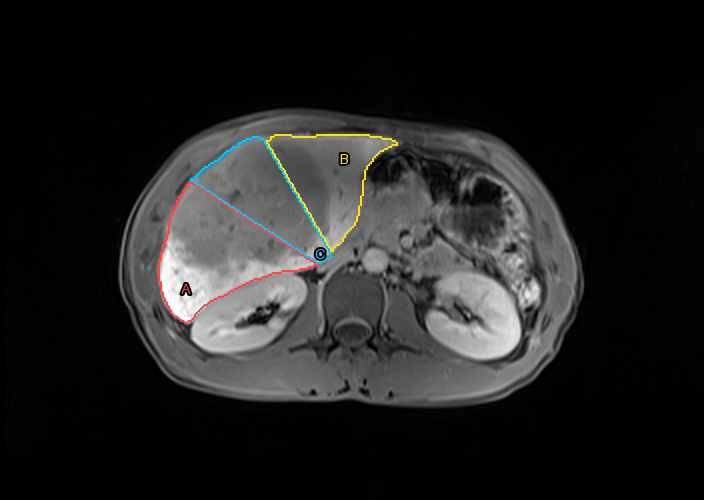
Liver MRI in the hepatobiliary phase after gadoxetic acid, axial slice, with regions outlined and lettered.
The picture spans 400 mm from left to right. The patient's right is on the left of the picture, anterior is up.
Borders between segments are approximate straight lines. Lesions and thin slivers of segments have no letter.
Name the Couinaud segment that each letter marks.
A: segment VI
B: segment IV
C: segment V